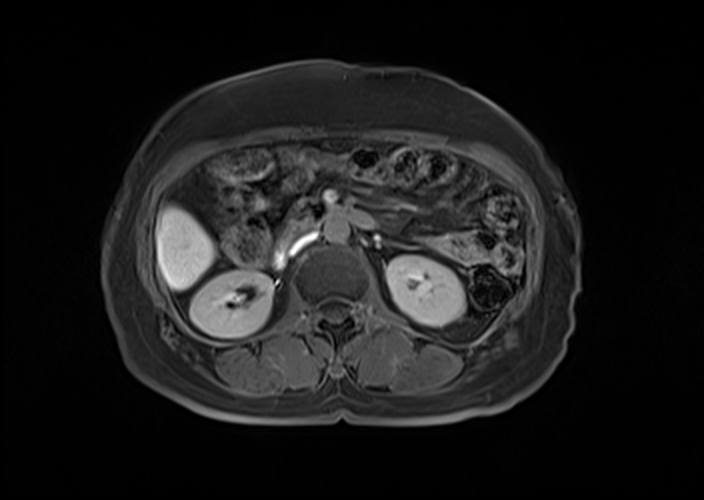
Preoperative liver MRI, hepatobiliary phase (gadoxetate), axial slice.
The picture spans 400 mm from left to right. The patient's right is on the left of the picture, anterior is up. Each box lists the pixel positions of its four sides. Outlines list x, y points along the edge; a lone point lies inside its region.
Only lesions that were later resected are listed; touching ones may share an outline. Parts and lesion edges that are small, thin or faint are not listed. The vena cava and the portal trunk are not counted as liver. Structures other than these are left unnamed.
Anatomy and findings:
- Liver: outline (168, 202) (187, 212) (217, 244) (217, 257) (213, 263) (193, 285) (181, 291) (172, 291) (158, 269) (156, 222) (158, 212)
- Right paraspinal muscle group (erector spinae): outline (282, 334) (293, 334) (304, 342) (321, 338) (331, 346) (331, 359) (321, 368) (319, 383) (313, 389) (290, 387) (283, 393) (258, 393) (240, 389) (222, 377) (218, 369) (222, 354) (230, 350) (251, 350) (261, 360) (264, 346)
- Left paraspinal muscle group (erector spinae): outline (360, 334) (403, 334) (416, 350) (426, 344) (445, 346) (461, 356) (463, 365) (457, 375) (429, 389) (404, 391) (387, 383) (366, 385) (360, 381) (360, 370) (346, 357) (346, 346)